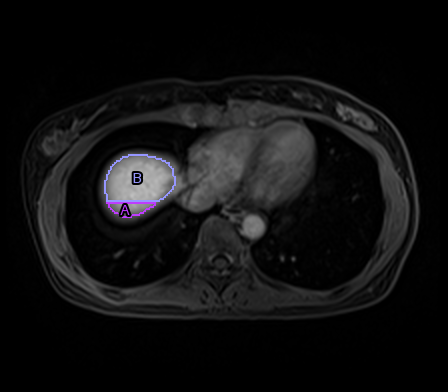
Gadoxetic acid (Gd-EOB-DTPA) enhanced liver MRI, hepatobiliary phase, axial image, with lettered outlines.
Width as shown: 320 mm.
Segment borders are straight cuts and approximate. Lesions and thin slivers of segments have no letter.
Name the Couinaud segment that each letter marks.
A: segment VII (right posterior section, superior)
B: segment VIII (right anterior section, superior)